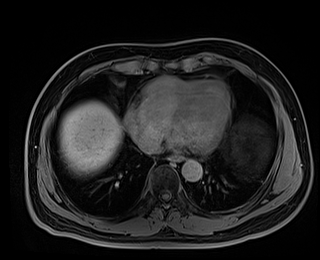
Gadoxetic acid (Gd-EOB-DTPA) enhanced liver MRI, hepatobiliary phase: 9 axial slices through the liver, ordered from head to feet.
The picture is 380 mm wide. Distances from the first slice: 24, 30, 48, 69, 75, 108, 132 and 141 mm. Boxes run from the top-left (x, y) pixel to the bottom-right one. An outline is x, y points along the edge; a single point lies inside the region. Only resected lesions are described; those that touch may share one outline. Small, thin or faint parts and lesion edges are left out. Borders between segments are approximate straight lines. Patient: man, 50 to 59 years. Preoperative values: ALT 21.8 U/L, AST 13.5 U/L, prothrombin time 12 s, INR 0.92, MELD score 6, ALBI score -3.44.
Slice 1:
Shows segments IV, VII and VIII.
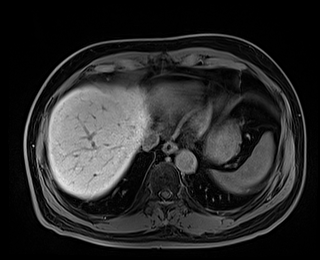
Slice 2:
Shows segments IV, VII and VIII.
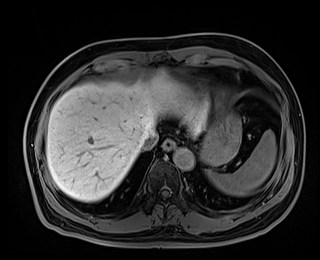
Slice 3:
Shows segments II, IV, VII and VIII.
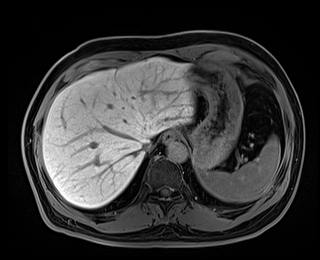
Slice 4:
Shows segments II, IV, VII and VIII.
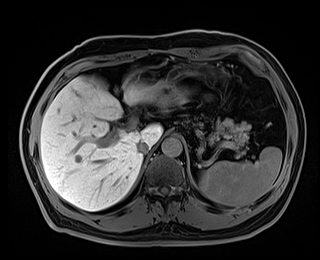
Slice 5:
Shows segments I, III, IV, VII and VIII. Hepatic lesion at (74, 154) to (82, 163), in segment VIII, measuring 13 mm on this slice, hypointense relative to the liver.
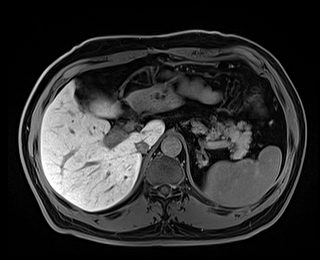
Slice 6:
Shows segments I, IV, V and VI. Hepatic lesion at (74, 154) to (82, 161), located in segment V, longest diameter 11 mm here.
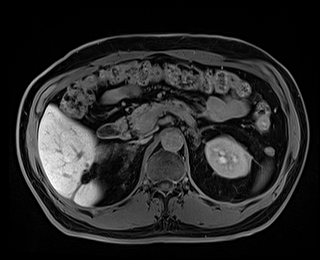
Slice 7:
Shows segments V and VI.
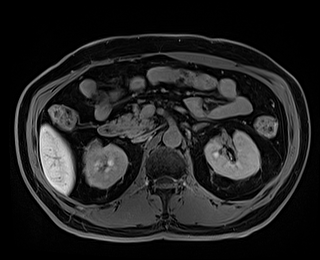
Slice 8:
Shows the liver.
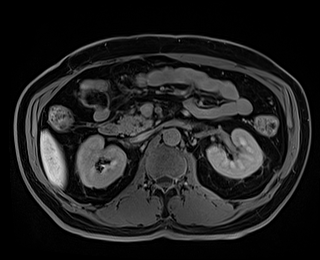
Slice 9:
Shows the liver.
Summary: hepatic lesion in segment VIII, up to 13 mm across; later resected. Histology of the resected specimen: hepatocellular carcinoma. Pathology of the surrounding liver: fibrosis or cirrhosis.
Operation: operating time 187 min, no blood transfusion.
No post-hepatectomy liver failure of grade B or C was recorded.